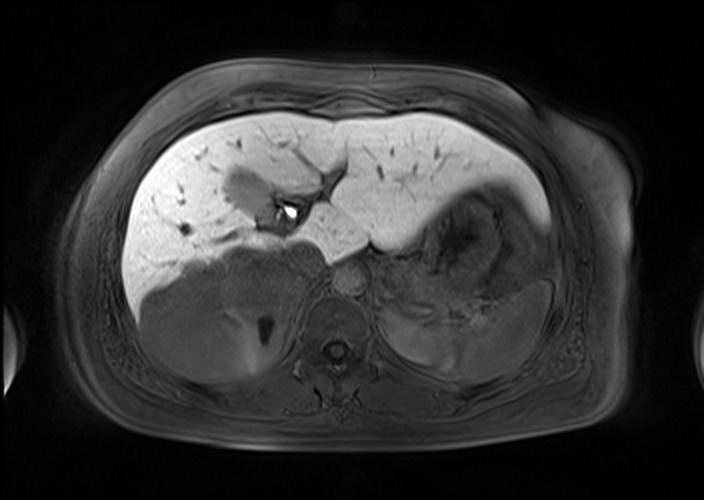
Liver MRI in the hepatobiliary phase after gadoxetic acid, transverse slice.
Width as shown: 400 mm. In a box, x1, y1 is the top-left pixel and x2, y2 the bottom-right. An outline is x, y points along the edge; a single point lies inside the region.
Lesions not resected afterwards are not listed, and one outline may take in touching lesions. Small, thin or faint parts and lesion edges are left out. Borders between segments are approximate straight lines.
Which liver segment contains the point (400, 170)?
S3.
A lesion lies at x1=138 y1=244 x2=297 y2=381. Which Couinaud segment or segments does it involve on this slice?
S6.
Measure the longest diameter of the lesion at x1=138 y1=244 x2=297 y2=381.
About 96 mm.
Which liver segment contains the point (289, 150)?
S4.
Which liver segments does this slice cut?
S1, S3, S4, S5 and S6.
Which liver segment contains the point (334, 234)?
S1.
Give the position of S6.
x1=120 y1=216 x2=307 y2=381.